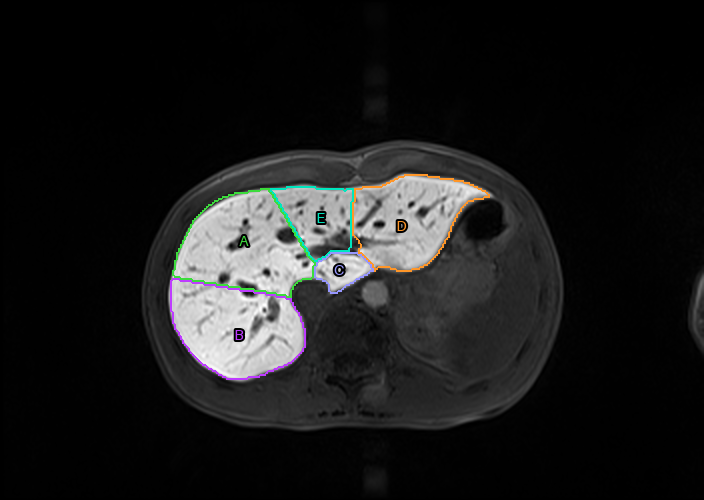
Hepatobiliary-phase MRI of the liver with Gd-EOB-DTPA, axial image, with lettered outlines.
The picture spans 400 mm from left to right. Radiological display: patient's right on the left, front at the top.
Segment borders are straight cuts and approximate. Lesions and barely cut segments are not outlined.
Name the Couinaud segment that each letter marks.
A: segment VIII (right anterior section, superior)
B: segment VII (right posterior section, superior)
C: segment I (caudate lobe)
D: segment II (left lateral section, superior)
E: segment IV (left medial section)